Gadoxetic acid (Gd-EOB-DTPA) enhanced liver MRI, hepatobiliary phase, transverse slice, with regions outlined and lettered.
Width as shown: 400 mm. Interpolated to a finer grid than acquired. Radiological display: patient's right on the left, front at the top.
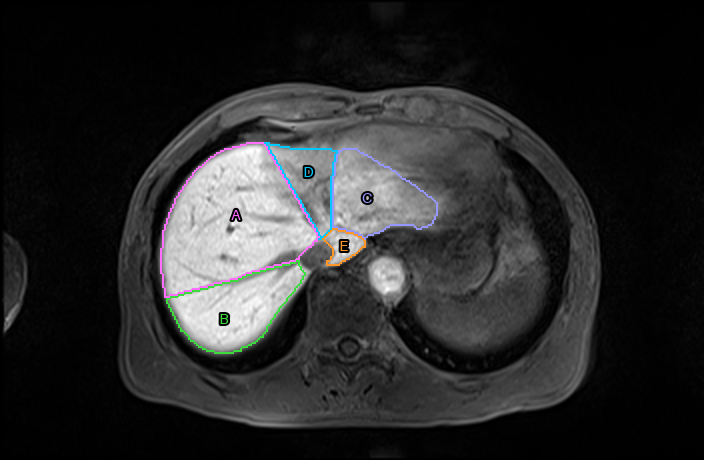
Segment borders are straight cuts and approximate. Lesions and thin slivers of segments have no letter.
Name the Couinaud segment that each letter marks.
A: segment VIII
B: segment VII
C: segment II
D: segment IV
E: segment I